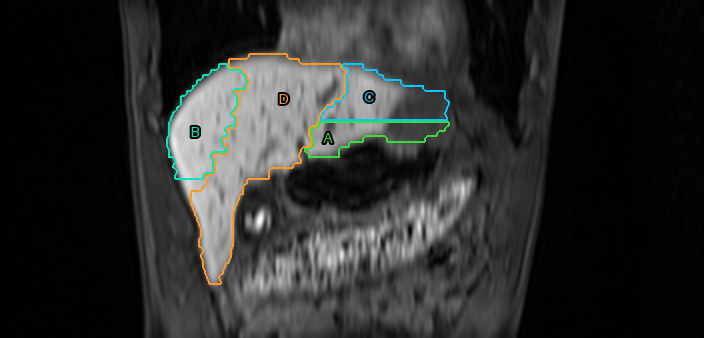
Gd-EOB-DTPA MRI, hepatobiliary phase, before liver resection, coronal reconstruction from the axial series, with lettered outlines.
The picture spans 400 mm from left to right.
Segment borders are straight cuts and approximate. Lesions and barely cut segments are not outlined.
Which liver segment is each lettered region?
A: segment III
B: segment VIII
C: segment II
D: segment IV